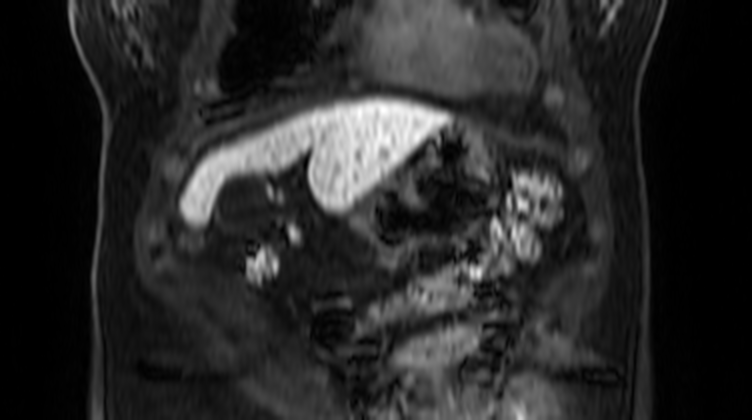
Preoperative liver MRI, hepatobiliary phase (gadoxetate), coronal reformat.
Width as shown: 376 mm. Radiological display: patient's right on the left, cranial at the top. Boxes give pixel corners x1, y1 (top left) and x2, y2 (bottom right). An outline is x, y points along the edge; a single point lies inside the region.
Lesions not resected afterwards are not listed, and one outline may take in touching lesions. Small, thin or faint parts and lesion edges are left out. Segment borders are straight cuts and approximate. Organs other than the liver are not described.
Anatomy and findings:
- Segment II (left lateral section, superior): outline 359,100 412,100 444,112 447,122 422,139 322,139 322,125 334,104 356,104
- Segment III (left lateral section, inferior): outline 319,140 419,142 348,207 327,207 314,194 308,178 310,149
- Segment IV (left medial section): outline 333,104 321,125 321,139 288,167 278,171 239,171 227,175 218,187 202,171 204,161 213,152 282,124 301,112 330,108
- Segment V (right anterior section, inferior): outline 197,172 204,172 217,190 205,226 201,229 207,237 205,246 199,247 196,255 189,255 188,249 182,246 178,233 190,230 188,226 190,221 182,210 182,197
- Liver lesion: outline 191,224 200,224 201,230 205,233 203,237 205,241 205,246 199,247 197,249 196,255 189,255 188,249 186,247 183,247 180,242 180,233 188,232 190,230; lying in segment V; longest diameter 17 mm here; hypointense to the surrounding liver